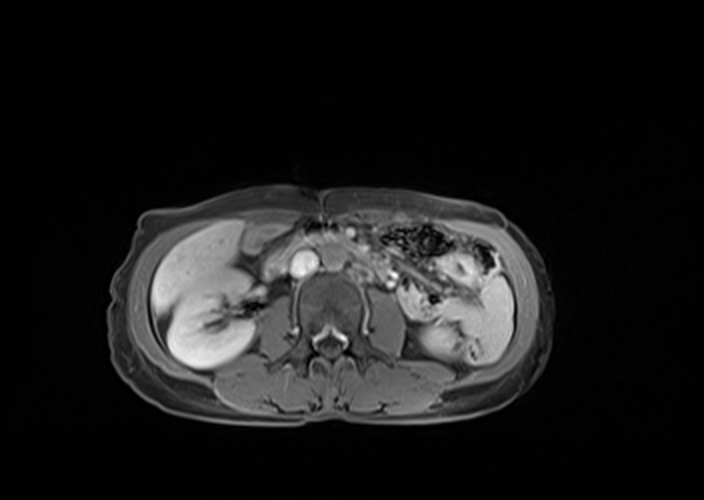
Preoperative liver MRI, hepatobiliary phase (gadoxetate), axial image.
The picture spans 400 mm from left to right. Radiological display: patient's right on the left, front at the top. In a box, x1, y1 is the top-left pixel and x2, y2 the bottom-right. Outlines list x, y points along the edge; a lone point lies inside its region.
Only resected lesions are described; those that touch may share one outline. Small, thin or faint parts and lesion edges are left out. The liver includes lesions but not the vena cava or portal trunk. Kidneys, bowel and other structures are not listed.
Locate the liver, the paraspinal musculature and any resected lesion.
The liver occupies outline 230,220 241,224 231,259 186,289 167,309 156,313 152,309 152,280 168,254 190,236. Right paraspinal musculature: x1=212 y1=368 x2=319 y2=415. The left paraspinal musculature lies at x1=338 y1=368 x2=437 y2=413.